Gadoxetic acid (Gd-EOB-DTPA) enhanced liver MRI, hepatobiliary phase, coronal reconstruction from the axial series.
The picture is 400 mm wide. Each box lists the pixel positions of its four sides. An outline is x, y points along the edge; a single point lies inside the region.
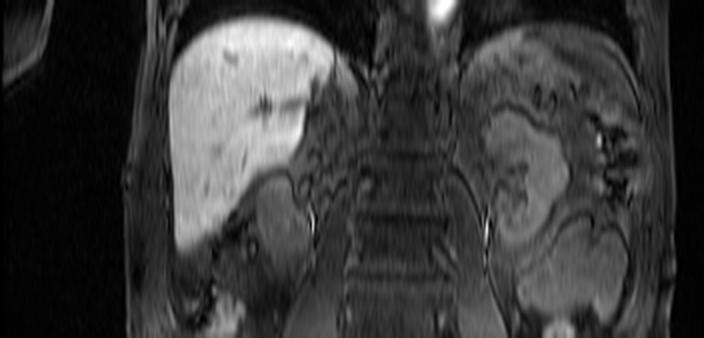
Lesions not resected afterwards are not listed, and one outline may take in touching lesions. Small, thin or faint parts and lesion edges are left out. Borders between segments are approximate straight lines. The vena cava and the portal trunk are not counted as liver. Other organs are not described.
{"liver": "outline (227, 16) (278, 16) (281, 21) (296, 21) (329, 43) (331, 67) (325, 83) (309, 85) (299, 146) (291, 157) (284, 163) (257, 168) (247, 180) (239, 204) (217, 223) (217, 230) (207, 231) (182, 252) (172, 236) (168, 80) (186, 43)", "spleen": "outline (567, 37) (573, 42) (590, 42) (599, 53) (613, 59) (629, 85) (630, 105) (617, 110) (610, 104) (600, 88) (602, 80) (596, 70) (582, 57) (560, 46)"}
No resected lesion lies on this slice.